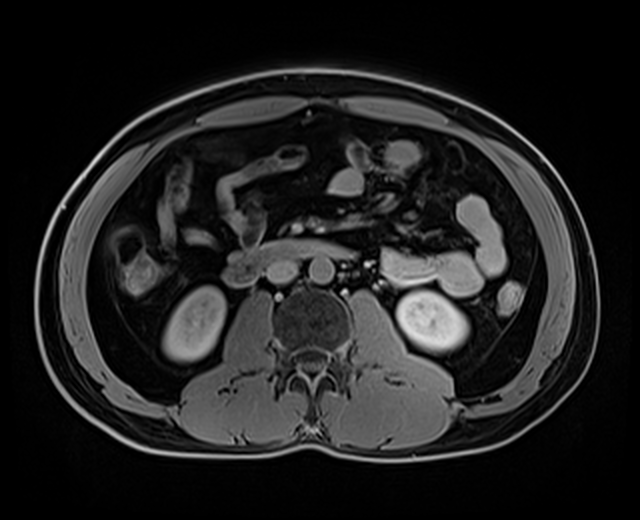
Preoperative liver MRI, hepatobiliary phase (gadoxetate), transverse slice.
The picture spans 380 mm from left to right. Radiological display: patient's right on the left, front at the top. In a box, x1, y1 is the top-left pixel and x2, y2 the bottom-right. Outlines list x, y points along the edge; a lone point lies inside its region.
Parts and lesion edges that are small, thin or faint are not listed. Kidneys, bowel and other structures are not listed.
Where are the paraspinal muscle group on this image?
The right paraspinal muscle group is seen at x1=182 y1=380 x2=305 y2=441. Left paraspinal muscle group: x1=320 y1=376 x2=447 y2=445.